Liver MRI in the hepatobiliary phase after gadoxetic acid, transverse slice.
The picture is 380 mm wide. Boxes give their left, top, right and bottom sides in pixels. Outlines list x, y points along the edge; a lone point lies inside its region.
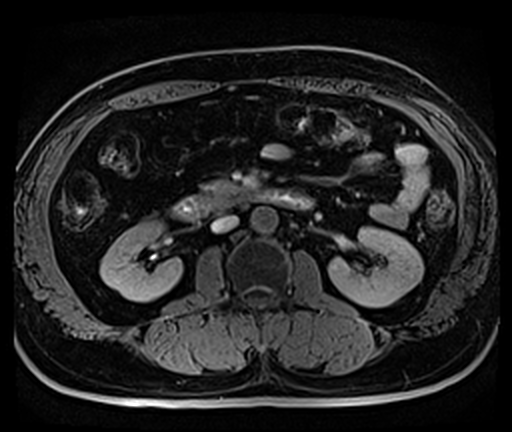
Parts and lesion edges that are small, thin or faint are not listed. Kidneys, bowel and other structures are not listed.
The right paraspinal musculature is seen at outline (194, 316) (201, 316) (206, 324) (221, 318) (228, 326) (242, 320) (253, 326) (253, 339) (241, 352) (243, 365) (239, 369) (204, 365) (199, 371) (176, 371) (144, 349) (146, 334) (154, 326) (173, 324) (177, 328). The left paraspinal musculature occupies outline (296, 312) (307, 312) (312, 318) (351, 320) (367, 328) (373, 342) (371, 355) (343, 375) (328, 375) (324, 371) (327, 361) (315, 367) (284, 365) (280, 361) (280, 350) (274, 349) (266, 337) (266, 324) (281, 318) (291, 326).